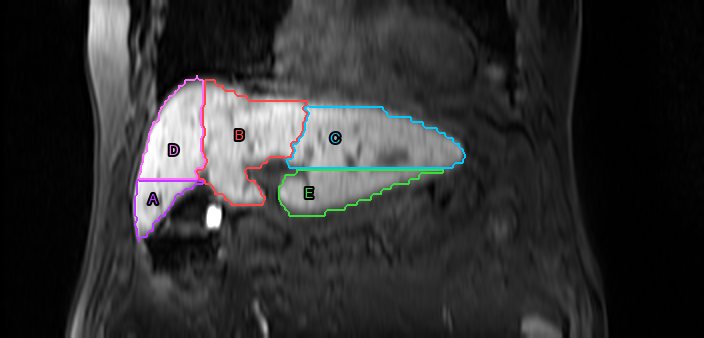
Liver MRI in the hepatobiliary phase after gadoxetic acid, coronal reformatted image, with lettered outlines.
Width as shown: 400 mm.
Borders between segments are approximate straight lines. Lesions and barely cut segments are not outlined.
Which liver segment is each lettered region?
A: segment V
B: segment IV
C: segment II
D: segment VIII
E: segment III